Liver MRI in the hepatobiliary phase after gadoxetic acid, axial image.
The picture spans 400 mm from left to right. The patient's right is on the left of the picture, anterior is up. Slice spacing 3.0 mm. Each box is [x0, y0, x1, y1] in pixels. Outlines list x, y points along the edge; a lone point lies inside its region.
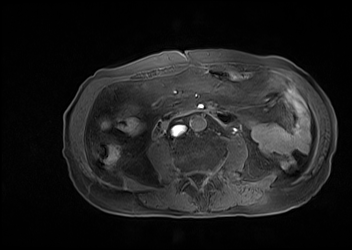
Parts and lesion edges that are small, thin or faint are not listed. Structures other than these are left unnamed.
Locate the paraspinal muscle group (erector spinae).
Right paraspinal muscle group (erector spinae): [137, 188, 193, 209]. The left paraspinal muscle group (erector spinae) occupies [207, 183, 259, 209].